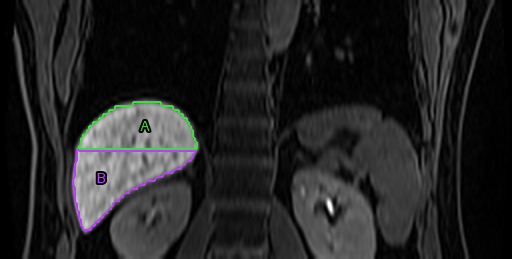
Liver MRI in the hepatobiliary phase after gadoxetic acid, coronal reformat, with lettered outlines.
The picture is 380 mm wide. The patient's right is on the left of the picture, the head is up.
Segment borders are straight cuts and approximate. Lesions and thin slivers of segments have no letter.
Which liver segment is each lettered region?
A: segment VII (right posterior section, superior)
B: segment VI (right posterior section, inferior)